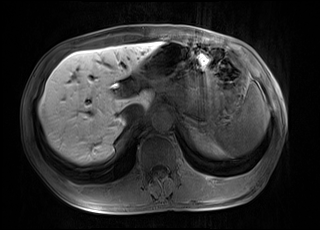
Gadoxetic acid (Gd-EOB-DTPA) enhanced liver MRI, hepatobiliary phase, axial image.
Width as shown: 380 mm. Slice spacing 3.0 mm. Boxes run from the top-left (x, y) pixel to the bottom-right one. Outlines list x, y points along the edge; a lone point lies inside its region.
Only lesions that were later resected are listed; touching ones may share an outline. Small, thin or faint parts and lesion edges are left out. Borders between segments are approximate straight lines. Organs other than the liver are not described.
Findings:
- S1: (144, 98)
- S3: (133, 54)
- S4: (104, 64)
- S7: (85, 137)
- S8: (70, 89)
No lesion that was later resected is cut by this slice.